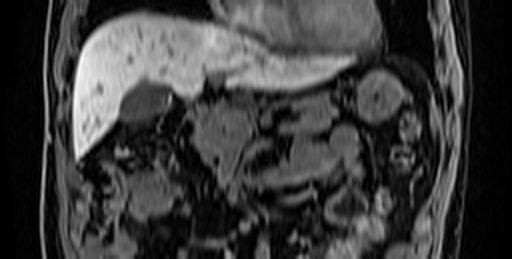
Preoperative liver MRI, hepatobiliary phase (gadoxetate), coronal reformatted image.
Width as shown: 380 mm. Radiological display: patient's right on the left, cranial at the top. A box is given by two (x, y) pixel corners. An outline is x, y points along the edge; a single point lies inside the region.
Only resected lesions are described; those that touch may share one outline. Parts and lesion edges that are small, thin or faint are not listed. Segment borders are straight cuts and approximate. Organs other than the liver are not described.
Segment 2 is seen at outline (214, 28) (222, 28) (224, 32) (232, 32) (234, 36) (244, 36) (246, 40) (254, 40) (275, 57) (351, 59) (348, 64) (344, 64) (342, 68) (338, 68) (322, 80) (318, 76) (230, 76) (228, 72) (212, 72). Segment 3 is seen at outline (229, 77) (318, 77) (319, 80) (314, 84) (305, 84) (302, 88) (243, 88) (240, 84) (231, 88) (228, 83). Segment 4: outline (166, 16) (178, 16) (180, 20) (194, 20) (196, 24) (213, 25) (211, 72) (203, 78) (201, 91) (194, 100) (185, 100) (170, 84) (152, 83) (158, 79) (156, 69) (168, 47) (166, 41) (170, 39) (166, 31). Segment 5: outline (76, 77) (157, 77) (157, 79) (141, 80) (132, 88) (129, 88) (123, 94) (119, 102) (119, 112) (109, 128) (80, 157) (77, 157) (74, 152) (74, 122) (72, 120). Segment 8: outline (131, 12) (156, 12) (158, 16) (165, 16) (165, 31) (169, 39) (165, 41) (167, 47) (155, 69) (157, 76) (76, 76) (80, 53) (88, 37) (101, 24) (107, 24) (117, 16) (129, 16).
No lesion that was later resected is cut by this slice.